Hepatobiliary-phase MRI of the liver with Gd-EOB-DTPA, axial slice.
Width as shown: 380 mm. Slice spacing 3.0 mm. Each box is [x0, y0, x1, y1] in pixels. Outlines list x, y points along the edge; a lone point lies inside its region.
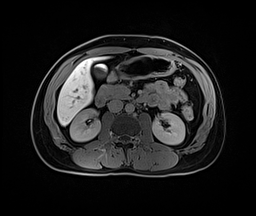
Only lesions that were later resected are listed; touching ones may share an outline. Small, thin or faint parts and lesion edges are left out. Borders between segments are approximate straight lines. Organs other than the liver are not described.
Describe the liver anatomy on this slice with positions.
Couinaud segment V occupies outline 87,59 92,60 89,67 89,74 92,81 91,93 61,91 64,83 74,69 81,62. Couinaud segment VI lies at outline 60,92 91,94 90,101 81,108 65,125 60,122 57,113 57,105.
No resected lesion lies on this slice.